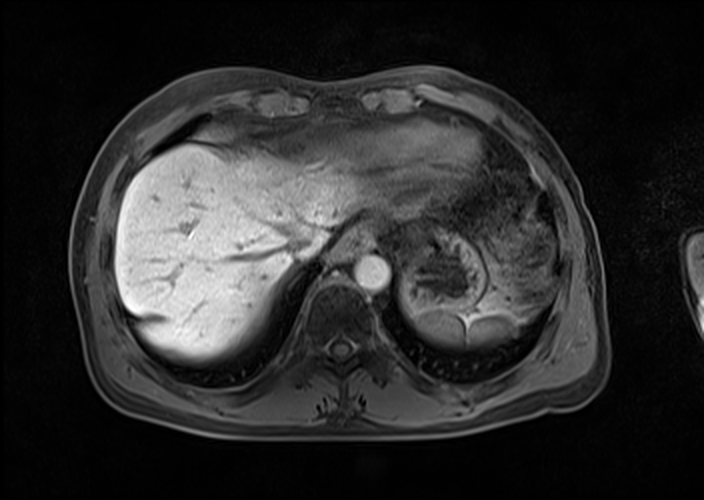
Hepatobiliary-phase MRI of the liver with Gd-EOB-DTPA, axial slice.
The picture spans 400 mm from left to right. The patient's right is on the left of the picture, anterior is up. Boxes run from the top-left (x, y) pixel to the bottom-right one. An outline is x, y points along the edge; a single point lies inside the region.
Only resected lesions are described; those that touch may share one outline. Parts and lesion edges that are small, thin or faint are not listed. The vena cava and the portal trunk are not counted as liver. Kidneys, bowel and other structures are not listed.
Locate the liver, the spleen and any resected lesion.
Liver: (114, 144) to (355, 359). The spleen is seen at (422, 314) to (463, 339) and (470, 322) to (497, 337).